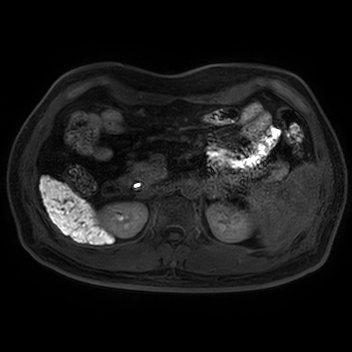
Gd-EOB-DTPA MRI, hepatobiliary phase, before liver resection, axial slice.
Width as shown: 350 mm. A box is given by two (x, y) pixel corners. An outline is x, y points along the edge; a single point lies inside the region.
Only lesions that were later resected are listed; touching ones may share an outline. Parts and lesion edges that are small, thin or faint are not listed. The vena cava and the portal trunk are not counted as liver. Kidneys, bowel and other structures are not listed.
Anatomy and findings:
- Liver: outline (43, 177) (65, 185) (74, 196) (84, 200) (92, 212) (95, 222) (104, 231) (113, 235) (116, 241) (108, 245) (82, 244) (74, 241) (51, 217) (40, 189) (40, 183)
- Spleen: outline (303, 163) (314, 166) (317, 174) (317, 186) (308, 218) (291, 238) (274, 247) (269, 247) (260, 236) (256, 221) (257, 205) (262, 200) (263, 193) (272, 187) (280, 186) (290, 172)
- Right paraspinal muscle group: outline (138, 244) (146, 244) (156, 250) (161, 244) (167, 244) (172, 248) (171, 260) (163, 266) (161, 256) (158, 266) (133, 270) (91, 264) (78, 256) (79, 253) (115, 254) (124, 248)
- Left paraspinal muscle group: outline (203, 245) (232, 248) (243, 251) (249, 255) (265, 257) (270, 261) (270, 264) (251, 272) (210, 273) (193, 270) (178, 261) (177, 248) (179, 246) (201, 249)